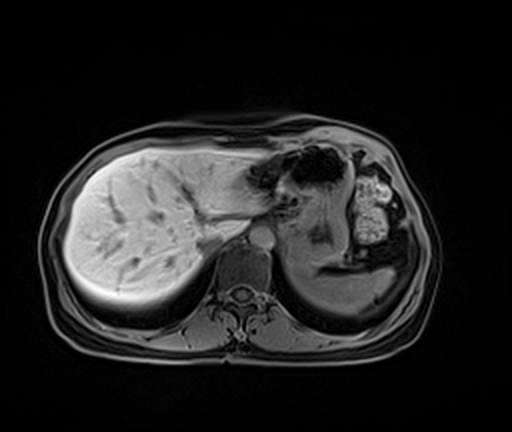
Gd-EOB-DTPA MRI, hepatobiliary phase, before liver resection, transverse slice.
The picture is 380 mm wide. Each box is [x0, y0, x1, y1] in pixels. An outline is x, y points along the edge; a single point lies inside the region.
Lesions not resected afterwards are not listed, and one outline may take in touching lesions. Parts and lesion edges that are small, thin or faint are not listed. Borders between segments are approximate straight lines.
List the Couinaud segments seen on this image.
Segments 1, 3, 4, 7 and 8.
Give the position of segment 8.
Outline 108,164 132,186 147,194 172,218 197,232 201,236 197,243 191,247 172,249 135,259 108,259 91,263 66,261 64,242 70,227 74,202 82,193 86,182.
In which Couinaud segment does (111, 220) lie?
Segment 8.